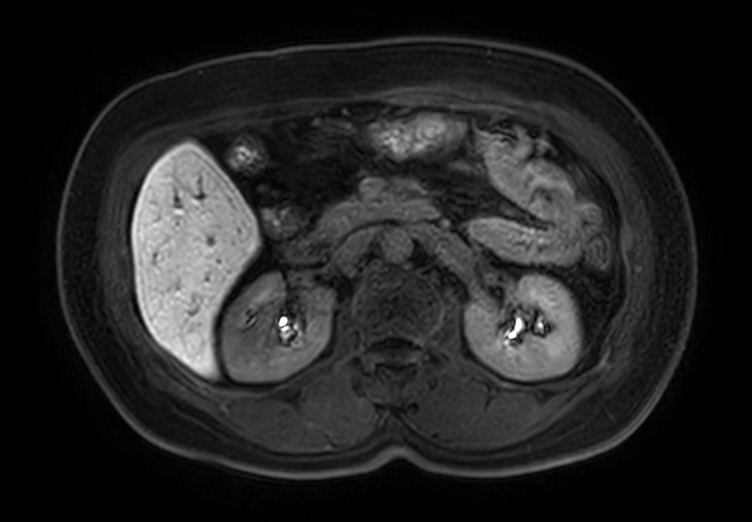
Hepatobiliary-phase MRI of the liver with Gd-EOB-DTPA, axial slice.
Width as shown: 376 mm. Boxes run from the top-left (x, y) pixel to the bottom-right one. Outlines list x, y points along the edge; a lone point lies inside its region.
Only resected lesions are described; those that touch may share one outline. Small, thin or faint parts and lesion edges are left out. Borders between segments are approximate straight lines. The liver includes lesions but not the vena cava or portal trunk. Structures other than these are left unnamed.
The liver is seen at (132, 144) to (257, 375). Right paraspinal musculature: (232, 370) to (385, 449). The left paraspinal musculature is seen at (404, 368) to (543, 441).
No resected lesion lies on this slice.